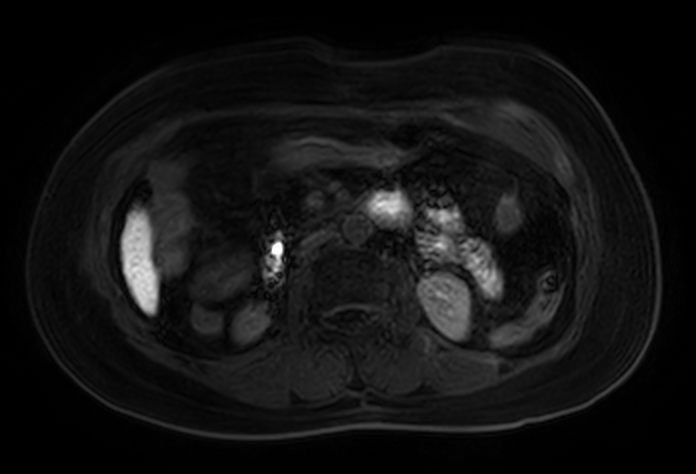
Gadoxetic acid (Gd-EOB-DTPA) enhanced liver MRI, hepatobiliary phase, transverse slice.
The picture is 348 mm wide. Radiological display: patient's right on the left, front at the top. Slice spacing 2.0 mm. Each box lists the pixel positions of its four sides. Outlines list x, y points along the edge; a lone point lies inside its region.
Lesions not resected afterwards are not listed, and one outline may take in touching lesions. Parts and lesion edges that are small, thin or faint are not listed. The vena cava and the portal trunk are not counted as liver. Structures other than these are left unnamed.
The liver lies at left=122, top=206, right=157, bottom=311. The right paraspinal muscle group (erector spinae) lies at (290, 368). The left paraspinal muscle group (erector spinae) is seen at left=364, top=336, right=497, bottom=395.
This slice passes through no resected lesion.